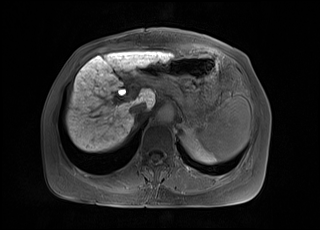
Gadoxetic acid (Gd-EOB-DTPA) enhanced liver MRI, hepatobiliary phase, axial slice.
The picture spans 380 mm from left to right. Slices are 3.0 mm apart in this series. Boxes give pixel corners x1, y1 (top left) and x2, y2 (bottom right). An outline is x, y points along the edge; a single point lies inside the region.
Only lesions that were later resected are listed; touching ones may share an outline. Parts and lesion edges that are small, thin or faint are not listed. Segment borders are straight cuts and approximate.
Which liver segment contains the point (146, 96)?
S1.
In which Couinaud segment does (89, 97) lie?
S5.
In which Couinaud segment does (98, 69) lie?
S4.
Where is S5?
Outline 79,72 109,90 108,97 105,99 107,104 114,107 127,103 130,105 128,109 83,114 68,114 71,107 75,79.
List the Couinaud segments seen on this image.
S1, S3, S4, S5 and S6.